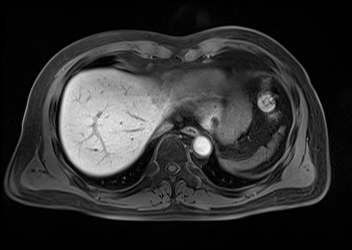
Hepatobiliary-phase MRI of the liver with Gd-EOB-DTPA, axial image.
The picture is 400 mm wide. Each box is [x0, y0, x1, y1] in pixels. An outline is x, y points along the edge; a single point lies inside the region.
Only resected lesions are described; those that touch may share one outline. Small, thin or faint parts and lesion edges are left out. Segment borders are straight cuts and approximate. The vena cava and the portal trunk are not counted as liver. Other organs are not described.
The liver lies at outline 102,68 115,69 146,80 164,95 170,104 170,109 168,114 156,126 154,132 147,139 141,152 135,159 114,173 92,175 79,168 70,159 66,150 62,146 59,133 59,117 65,88 69,84 69,81 83,71 and outline 208,103 218,103 221,105 220,123 216,129 205,129 201,126 201,107. The spleen occupies outline 270,143 273,143 273,149 271,156 267,159 265,159 264,161 251,167 237,166 237,163 240,162 241,160 247,160 252,157 261,147 268,147.
No lesion that was later resected is cut by this slice.